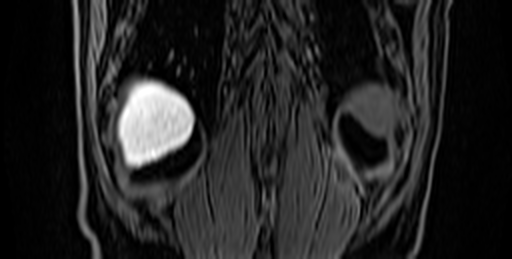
Gadoxetic acid (Gd-EOB-DTPA) enhanced liver MRI, hepatobiliary phase, coronal reconstruction from the axial series.
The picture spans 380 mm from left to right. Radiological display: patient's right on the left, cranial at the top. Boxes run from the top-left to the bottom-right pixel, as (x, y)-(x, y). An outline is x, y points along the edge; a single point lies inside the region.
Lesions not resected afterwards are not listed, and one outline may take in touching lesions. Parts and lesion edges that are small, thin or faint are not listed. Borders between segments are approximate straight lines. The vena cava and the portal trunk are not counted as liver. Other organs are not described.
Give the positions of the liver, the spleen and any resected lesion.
The liver lies at (116, 85)-(195, 169). The spleen occupies (352, 89)-(393, 137).
No resected lesion lies on this slice.